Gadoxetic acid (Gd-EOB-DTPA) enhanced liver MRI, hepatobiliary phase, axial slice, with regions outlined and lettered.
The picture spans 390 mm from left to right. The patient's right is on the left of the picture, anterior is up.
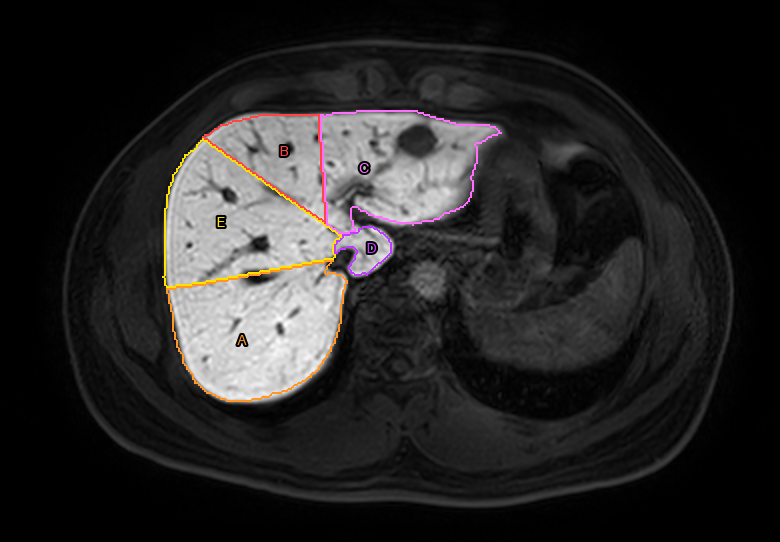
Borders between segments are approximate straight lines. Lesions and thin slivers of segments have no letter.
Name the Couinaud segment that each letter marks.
A: segment 7
B: segment 4
C: segment 2
D: segment 1
E: segment 8